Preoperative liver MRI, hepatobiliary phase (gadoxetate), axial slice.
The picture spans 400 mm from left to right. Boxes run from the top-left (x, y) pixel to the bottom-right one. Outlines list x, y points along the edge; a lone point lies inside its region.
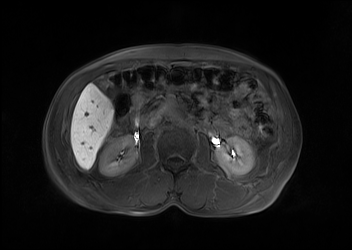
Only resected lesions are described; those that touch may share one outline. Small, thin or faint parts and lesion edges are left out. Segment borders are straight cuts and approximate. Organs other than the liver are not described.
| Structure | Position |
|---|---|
| segment 5 | (71, 83) to (113, 130) |
| segment 6 | (71, 129) to (108, 169) |
No lesion that was later resected is cut by this slice.